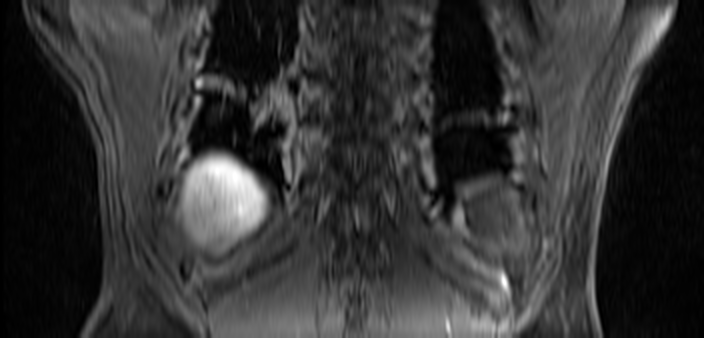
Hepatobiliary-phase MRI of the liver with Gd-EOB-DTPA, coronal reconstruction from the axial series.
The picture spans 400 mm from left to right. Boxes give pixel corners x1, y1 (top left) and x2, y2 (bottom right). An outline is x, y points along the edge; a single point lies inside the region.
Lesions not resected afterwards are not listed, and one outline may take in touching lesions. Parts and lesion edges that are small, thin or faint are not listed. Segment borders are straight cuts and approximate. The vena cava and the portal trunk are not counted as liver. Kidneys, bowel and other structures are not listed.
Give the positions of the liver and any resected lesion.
The liver is seen at x1=176 y1=158 x2=271 y2=242.
This slice passes through no resected lesion.